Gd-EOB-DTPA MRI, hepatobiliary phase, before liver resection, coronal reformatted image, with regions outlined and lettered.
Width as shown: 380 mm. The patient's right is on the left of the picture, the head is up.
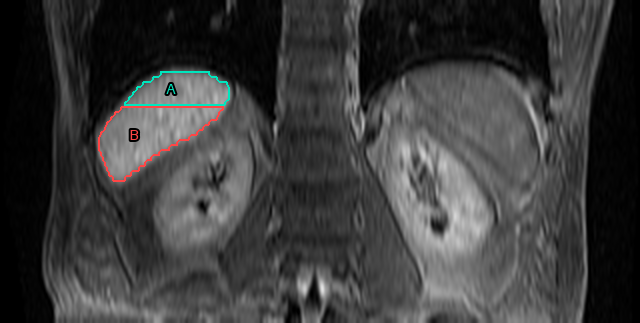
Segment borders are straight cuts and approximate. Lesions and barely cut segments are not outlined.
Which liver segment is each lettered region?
A: segment 7
B: segment 6